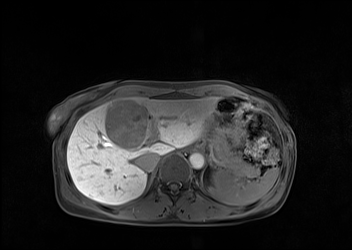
Preoperative liver MRI, hepatobiliary phase (gadoxetate), transverse slice.
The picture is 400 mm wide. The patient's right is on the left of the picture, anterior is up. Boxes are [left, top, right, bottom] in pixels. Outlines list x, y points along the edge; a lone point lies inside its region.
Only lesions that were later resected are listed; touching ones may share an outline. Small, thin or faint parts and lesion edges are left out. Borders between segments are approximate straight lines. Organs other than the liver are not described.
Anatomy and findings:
- Segment I: (161, 148)
- Segment II: (181, 121)
- Segment IV: (134, 120)
- Segment VII: (119, 188)
- Segment VIII: (91, 154)
- Lesion: [105, 100, 148, 149]; located in segment IV; 59 mm across on this slice; hypointense to the surrounding liver